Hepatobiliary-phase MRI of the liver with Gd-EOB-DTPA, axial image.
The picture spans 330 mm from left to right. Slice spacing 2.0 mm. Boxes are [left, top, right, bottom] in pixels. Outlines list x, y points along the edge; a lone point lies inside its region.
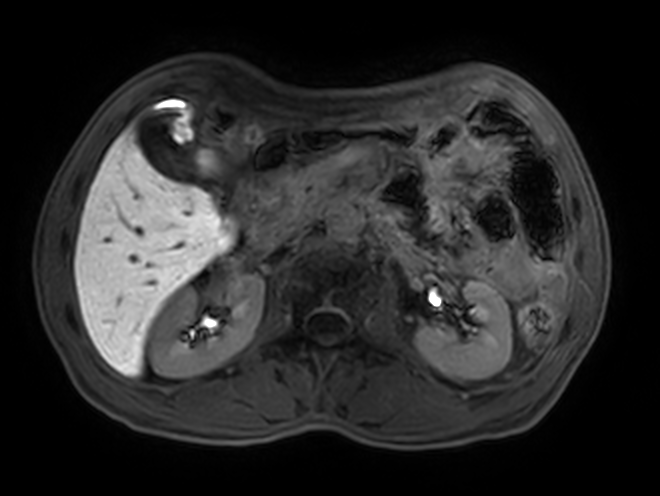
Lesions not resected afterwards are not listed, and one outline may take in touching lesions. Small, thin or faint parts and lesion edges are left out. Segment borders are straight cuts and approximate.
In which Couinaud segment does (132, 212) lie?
S5.
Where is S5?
Outline 126,132 133,136 141,155 158,174 172,182 193,186 209,198 229,234 221,251 209,255 74,261 90,188 108,150.
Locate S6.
Outline 210,254 215,255 180,283 149,320 141,344 139,371 128,375 108,363 84,323 74,262.
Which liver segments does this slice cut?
S5 and S6.
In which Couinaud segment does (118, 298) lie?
S6.